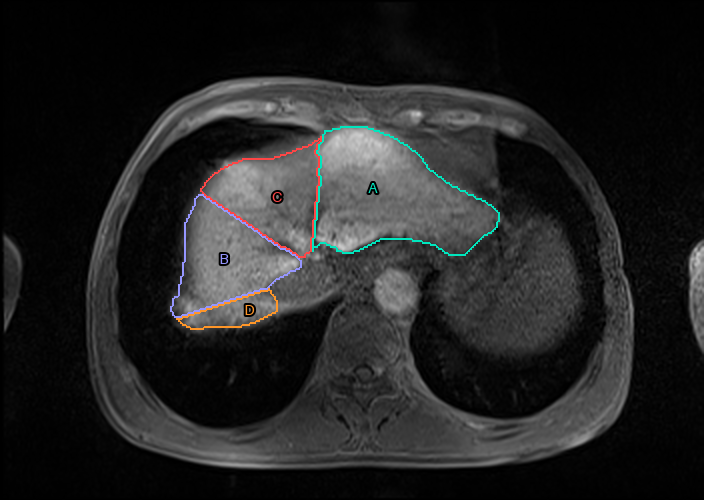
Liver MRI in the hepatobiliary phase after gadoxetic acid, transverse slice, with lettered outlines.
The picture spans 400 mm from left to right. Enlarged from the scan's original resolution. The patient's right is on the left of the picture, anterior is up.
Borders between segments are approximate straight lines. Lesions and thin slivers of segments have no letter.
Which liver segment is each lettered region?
A: segment 2
B: segment 8
C: segment 4
D: segment 7